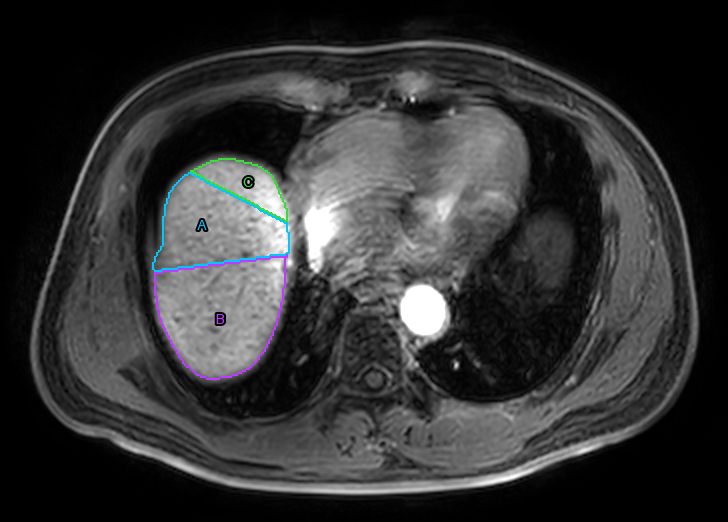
Preoperative liver MRI, hepatobiliary phase (gadoxetate), axial slice, with lettered outlines.
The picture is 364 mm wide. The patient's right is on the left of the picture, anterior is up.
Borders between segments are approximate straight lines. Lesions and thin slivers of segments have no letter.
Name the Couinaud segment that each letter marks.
A: segment VIII
B: segment VII
C: segment IV